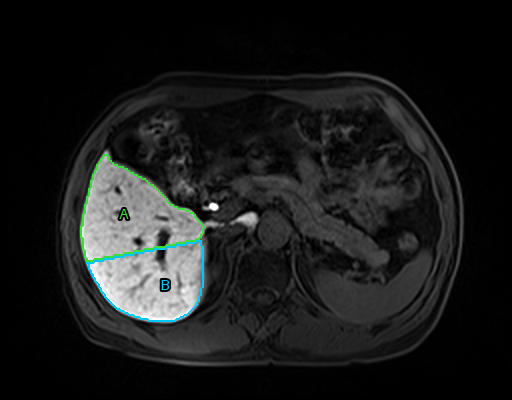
Preoperative liver MRI, hepatobiliary phase (gadoxetate), axial slice, with lettered outlines.
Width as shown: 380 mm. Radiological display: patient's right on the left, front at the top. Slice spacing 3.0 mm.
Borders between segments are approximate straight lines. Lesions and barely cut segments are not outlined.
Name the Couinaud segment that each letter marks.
A: segment V
B: segment VI